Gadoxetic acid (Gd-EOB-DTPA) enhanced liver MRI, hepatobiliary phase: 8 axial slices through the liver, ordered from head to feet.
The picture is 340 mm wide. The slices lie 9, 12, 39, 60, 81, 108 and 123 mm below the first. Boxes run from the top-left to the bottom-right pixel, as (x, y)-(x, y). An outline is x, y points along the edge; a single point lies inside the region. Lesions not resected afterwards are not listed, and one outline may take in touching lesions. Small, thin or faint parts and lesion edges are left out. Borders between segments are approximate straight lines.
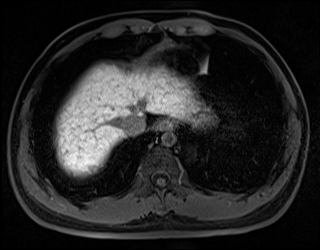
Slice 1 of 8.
Cuts segments II, IV, VII and VIII. Lesion at (193, 107)-(211, 125), located in segment II, 22 mm across on this slice, hypointense to the surrounding liver.
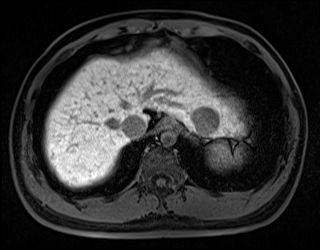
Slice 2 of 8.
Cuts segments I, II, IV, VII and VIII. Lesion at (190, 106)-(220, 136), in segment II, measuring 35 mm on this slice, darker than the surrounding parenchyma.
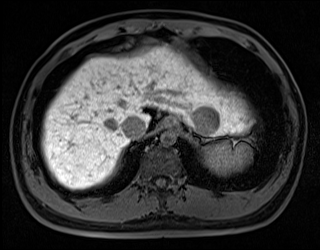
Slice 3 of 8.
Cuts segments I, II, IV, VII and VIII. Lesion at (190, 105)-(219, 135), lying in segment II, measuring 35 mm on this slice, hypointense to the surrounding liver.
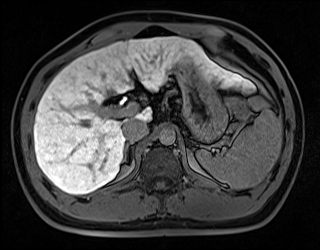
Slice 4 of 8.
Cuts segments I, III, IV, V and VI.
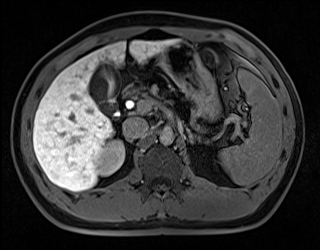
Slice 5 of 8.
Cuts segments III, IV, V and VI.
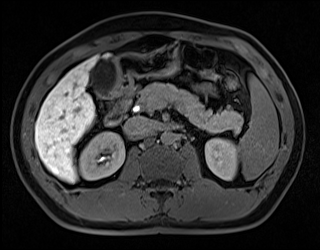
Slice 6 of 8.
Cuts segments V and VI.
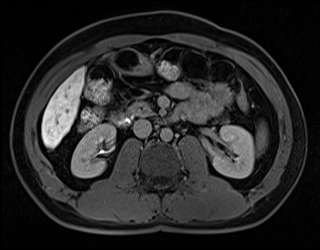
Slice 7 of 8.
Cuts the liver.
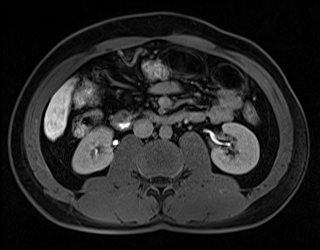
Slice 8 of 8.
Cuts the liver.
Impression: lesion in segment II, up to 38 mm across; later resected. Histology of the resected specimen: hepatocellular carcinoma. Pathology of the surrounding liver: fibrosis or cirrhosis.